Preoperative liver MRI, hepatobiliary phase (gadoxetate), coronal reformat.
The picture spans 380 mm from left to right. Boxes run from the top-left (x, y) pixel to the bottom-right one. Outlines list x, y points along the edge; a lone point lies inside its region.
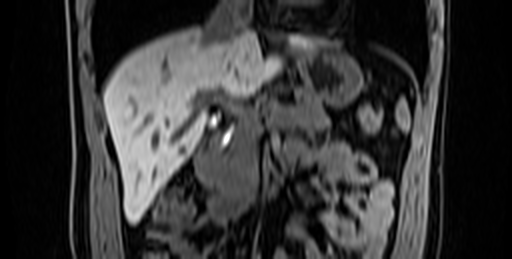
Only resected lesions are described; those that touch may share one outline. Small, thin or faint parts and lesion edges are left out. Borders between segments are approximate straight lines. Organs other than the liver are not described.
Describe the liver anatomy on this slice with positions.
Segment I lies at outline 239,32 255,33 263,57 263,83 250,96 233,96 220,84 228,59 228,45. Segment II is seen at outline 266,57 277,57 279,67 276,72 264,72 264,61 and point (298, 42). Segment V: outline 116,93 191,93 189,104 194,109 202,109 205,114 201,136 191,152 186,157 183,153 173,153 165,145 159,145 157,141 135,129 130,124. Segment VI occupies outline 106,93 115,93 129,124 135,130 139,130 159,146 165,146 173,154 183,154 183,160 157,187 151,201 141,211 136,222 130,221 124,209 124,179 104,104. Segment VIII: outline 181,28 200,28 209,45 214,41 217,45 227,45 227,59 218,88 199,88 196,92 116,92 116,69 124,57 149,40 157,40 167,32 179,32. Lesion: (178, 146) to (187, 157), lying in segment V, longest diameter 9 mm here, hypointense to the surrounding liver.